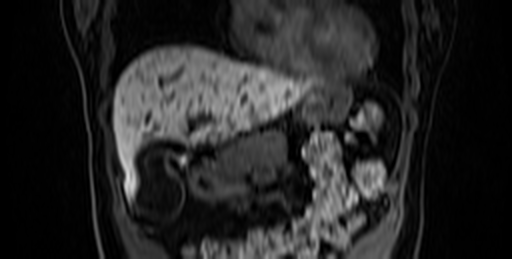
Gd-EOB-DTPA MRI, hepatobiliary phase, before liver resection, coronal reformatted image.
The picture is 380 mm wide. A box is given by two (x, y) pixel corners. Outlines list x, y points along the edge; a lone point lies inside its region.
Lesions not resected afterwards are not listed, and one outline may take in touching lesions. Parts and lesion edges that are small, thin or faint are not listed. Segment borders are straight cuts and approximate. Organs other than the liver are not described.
Located structures:
- Segment II (left lateral section, superior): outline (220, 58) (227, 58) (229, 62) (243, 62) (245, 66) (263, 66) (265, 70) (288, 74) (291, 78) (322, 78) (327, 85) (309, 89) (292, 106) (287, 106) (278, 114) (206, 114) (216, 89)
- Segment III (left lateral section, inferior): outline (214, 115) (273, 115) (273, 118) (269, 118) (267, 122) (259, 122) (257, 126) (251, 126) (248, 131) (230, 131) (228, 135) (218, 135) (216, 139) (193, 139) (192, 132) (196, 132) (199, 127) (205, 127) (207, 123) (213, 123)
- Segment IV (left medial section): outline (169, 45) (194, 45) (217, 54) (219, 68) (209, 109) (189, 116) (184, 139) (144, 139) (136, 147) (130, 124) (120, 122) (126, 116) (116, 87) (136, 58)
- Segment V (right anterior section, inferior): outline (114, 119) (118, 119) (120, 123) (128, 123) (135, 136) (135, 150) (131, 157) (131, 167) (135, 173) (132, 188) (124, 187) (124, 177) (128, 173) (118, 155)
No lesion that was later resected is cut by this slice.